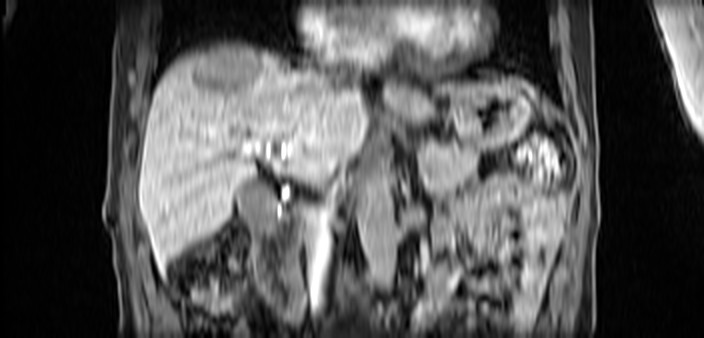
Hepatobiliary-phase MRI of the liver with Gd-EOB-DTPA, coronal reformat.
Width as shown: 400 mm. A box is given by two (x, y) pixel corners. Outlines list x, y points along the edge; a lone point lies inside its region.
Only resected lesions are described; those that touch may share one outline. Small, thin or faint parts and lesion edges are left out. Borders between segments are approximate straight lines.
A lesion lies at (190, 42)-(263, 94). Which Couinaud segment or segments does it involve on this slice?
S8.
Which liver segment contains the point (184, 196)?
S5.
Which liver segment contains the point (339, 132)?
S1.
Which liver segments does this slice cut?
S1, S4, S5 and S8.